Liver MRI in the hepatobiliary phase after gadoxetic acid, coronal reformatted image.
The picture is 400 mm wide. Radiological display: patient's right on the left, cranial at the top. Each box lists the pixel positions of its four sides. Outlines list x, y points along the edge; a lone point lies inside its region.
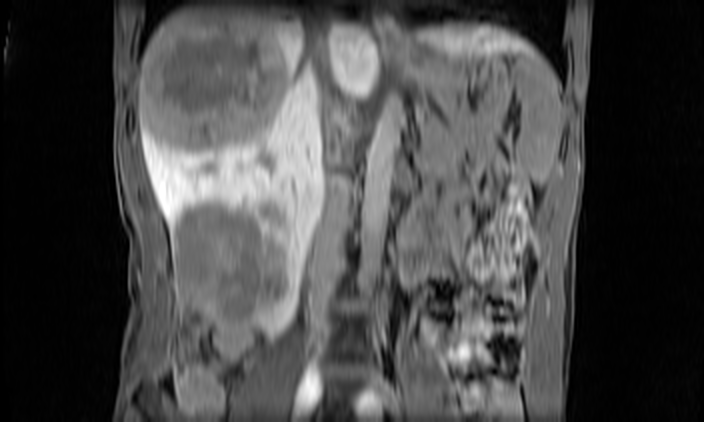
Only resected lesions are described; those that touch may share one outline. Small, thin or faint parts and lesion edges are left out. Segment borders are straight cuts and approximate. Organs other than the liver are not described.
On this slice:
- Couinaud segment I: left=326, top=21, right=379, bottom=104
- Couinaud segment II: (449, 45)
- Couinaud segment V: (291, 297)
- Couinaud segment VI: left=140, top=126, right=323, bottom=331
- Couinaud segment VII: left=140, top=5, right=317, bottom=126
- Focal liver lesion: left=142, top=11, right=287, bottom=152 and left=174, top=200, right=289, bottom=321; in Couinaud segment VII, partly also Couinaud segment VI; 96 mm across on this slice (largest piece); hypointense relative to the liver